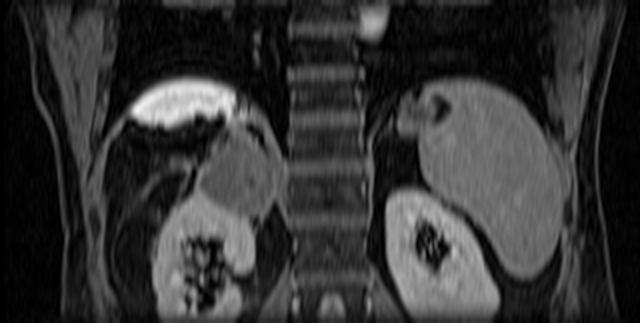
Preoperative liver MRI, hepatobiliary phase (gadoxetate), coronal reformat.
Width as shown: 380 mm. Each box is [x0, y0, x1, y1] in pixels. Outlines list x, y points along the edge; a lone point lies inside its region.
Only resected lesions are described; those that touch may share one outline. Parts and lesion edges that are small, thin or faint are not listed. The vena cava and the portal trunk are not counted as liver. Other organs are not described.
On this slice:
- Liver: [134, 81, 235, 125]
- Spleen: [422, 86, 559, 277]
- Focal liver lesion: [198, 121, 279, 216]; longest diameter 59 mm here; hypointense relative to the liver